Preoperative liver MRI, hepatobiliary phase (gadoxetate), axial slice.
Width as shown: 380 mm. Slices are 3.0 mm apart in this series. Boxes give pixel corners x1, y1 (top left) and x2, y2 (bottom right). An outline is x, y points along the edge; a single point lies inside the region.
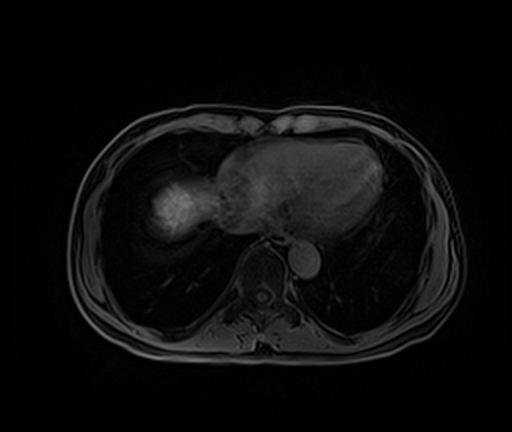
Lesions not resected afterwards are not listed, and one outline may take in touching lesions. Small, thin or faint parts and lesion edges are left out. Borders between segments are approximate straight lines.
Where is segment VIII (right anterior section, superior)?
Outline 168,190 207,208 207,213 203,217 185,231 175,235 164,235 156,229 154,223 156,200.
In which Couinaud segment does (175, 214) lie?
Segment VIII (right anterior section, superior).
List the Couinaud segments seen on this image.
Segments IV and VIII.
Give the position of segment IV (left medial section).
Outline 174,186 193,186 194,188 199,188 200,190 207,192 213,198 213,203 207,207 204,207 203,205 200,205 199,203 196,203 195,201 172,191.